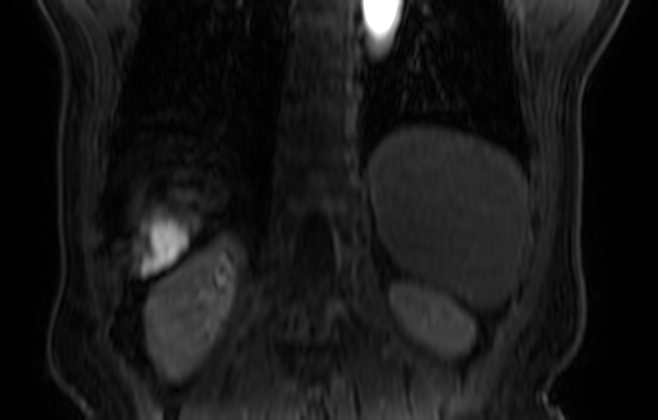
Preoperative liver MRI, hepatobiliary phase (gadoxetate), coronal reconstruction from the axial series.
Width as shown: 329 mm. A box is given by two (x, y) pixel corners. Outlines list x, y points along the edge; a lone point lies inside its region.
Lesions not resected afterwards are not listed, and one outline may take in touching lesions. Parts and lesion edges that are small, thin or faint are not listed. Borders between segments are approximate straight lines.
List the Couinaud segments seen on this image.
Segment VI.
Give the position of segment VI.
Outline (161, 220) (197, 226) (179, 229) (191, 238) (183, 241) (185, 246) (181, 254) (173, 257) (179, 261) (174, 267) (141, 271) (150, 262) (142, 250) (148, 246) (144, 241) (156, 236) (160, 230) (144, 225) (158, 224).